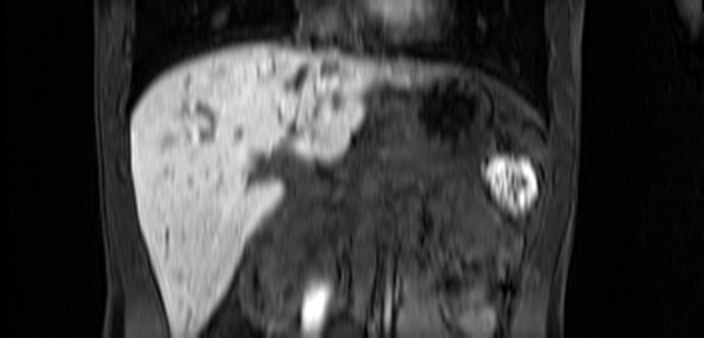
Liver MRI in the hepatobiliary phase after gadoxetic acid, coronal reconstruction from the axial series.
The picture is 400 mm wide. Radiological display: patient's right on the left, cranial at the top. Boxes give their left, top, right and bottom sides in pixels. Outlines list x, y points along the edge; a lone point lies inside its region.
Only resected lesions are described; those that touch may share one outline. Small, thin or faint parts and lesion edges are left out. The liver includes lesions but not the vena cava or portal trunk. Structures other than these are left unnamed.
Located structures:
- Liver: outline (225, 42) (313, 48) (315, 58) (322, 56) (318, 48) (331, 48) (372, 53) (373, 63) (455, 67) (424, 89) (400, 83) (367, 89) (367, 120) (351, 133) (340, 163) (318, 157) (305, 163) (288, 147) (265, 163) (259, 172) (281, 180) (279, 199) (251, 228) (199, 337) (170, 337) (130, 178) (130, 112) (169, 63)
No resected lesion lies on this slice.